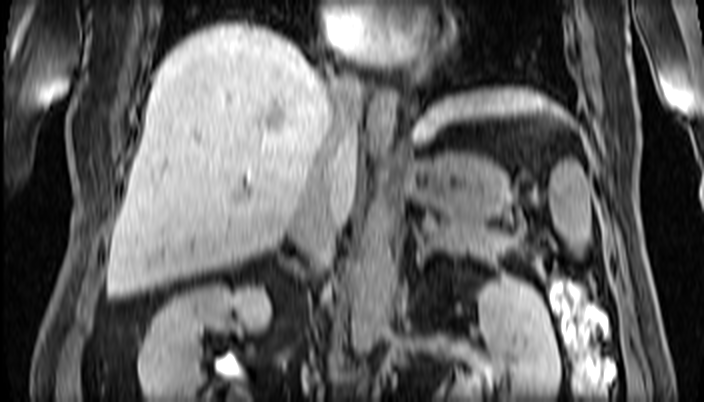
Preoperative liver MRI, hepatobiliary phase (gadoxetate), coronal reformatted image.
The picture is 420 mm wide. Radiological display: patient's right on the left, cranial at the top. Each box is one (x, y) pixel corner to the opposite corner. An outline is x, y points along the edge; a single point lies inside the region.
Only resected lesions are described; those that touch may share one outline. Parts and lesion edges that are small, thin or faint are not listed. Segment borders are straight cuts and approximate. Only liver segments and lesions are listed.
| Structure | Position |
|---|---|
| S1 | (342, 180) |
| S2 | (463, 105) |
| S5 | (159, 198) |
| S6 | (137, 258) |
| S8 | (239, 97) |
| focal liver lesion | (260, 101) to (287, 135); in S8; longest diameter 22 mm here; darker than the surrounding parenchyma |